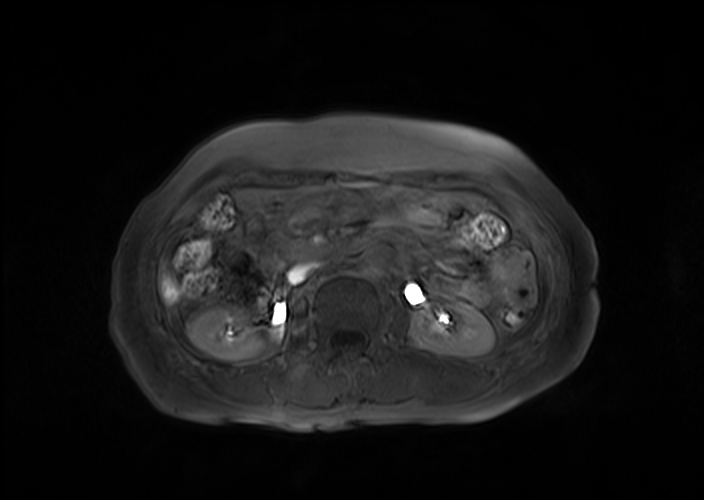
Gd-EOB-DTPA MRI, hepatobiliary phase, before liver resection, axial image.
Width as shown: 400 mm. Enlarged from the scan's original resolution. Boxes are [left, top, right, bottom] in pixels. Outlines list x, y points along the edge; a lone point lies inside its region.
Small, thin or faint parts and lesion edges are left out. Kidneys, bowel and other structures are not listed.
{"right paraspinal musculature": "(299, 384)", "left paraspinal musculature": "(430, 380)"}